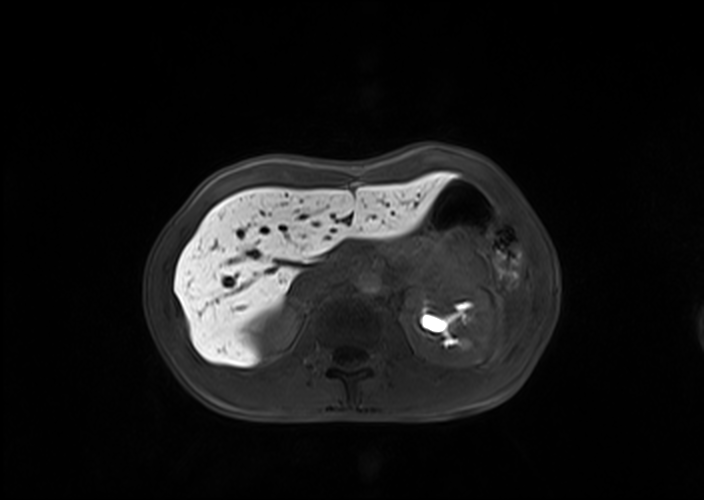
Gadoxetic acid (Gd-EOB-DTPA) enhanced liver MRI, hepatobiliary phase, axial slice.
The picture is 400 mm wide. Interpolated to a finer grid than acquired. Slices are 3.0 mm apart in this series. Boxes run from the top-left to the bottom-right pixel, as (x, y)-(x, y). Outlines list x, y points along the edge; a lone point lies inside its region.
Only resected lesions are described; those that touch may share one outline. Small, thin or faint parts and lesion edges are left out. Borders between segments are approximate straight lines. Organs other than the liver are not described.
Segment 3 lies at outline (430, 172) (455, 172) (457, 179) (439, 194) (425, 223) (417, 231) (395, 239) (350, 237) (356, 192) (360, 186) (401, 184). Segment 4 lies at outline (264, 188) (355, 190) (353, 215) (341, 218) (349, 233) (333, 249) (304, 263) (304, 256) (254, 191). Segment 5 occupies outline (244, 190) (253, 190) (257, 194) (305, 260) (289, 287) (178, 267) (202, 220) (222, 200). Segment 6 occupies outline (178, 268) (287, 288) (285, 299) (260, 315) (251, 326) (253, 343) (261, 354) (255, 365) (214, 363) (198, 353) (192, 343) (188, 316) (174, 293).
This slice passes through no resected lesion.